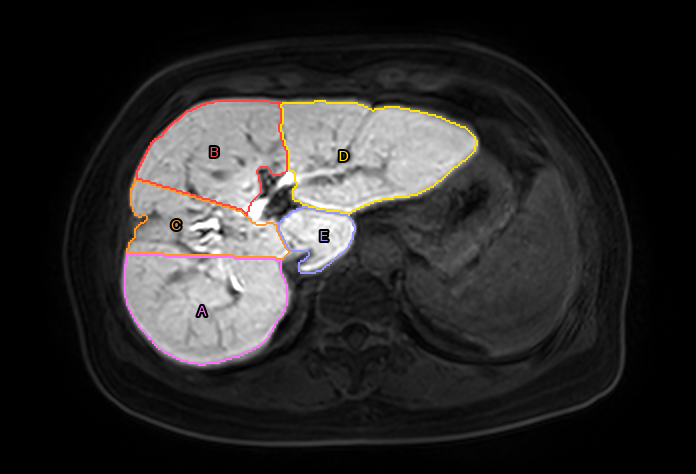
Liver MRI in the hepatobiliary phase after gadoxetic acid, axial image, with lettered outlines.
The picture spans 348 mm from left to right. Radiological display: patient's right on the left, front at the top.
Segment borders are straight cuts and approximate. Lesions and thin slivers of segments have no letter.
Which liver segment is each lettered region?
A: segment VII
B: segment IV
C: segment VIII
D: segment II
E: segment I